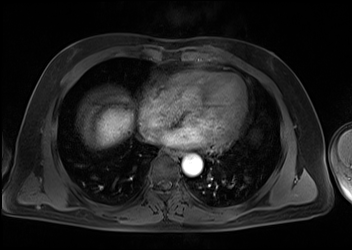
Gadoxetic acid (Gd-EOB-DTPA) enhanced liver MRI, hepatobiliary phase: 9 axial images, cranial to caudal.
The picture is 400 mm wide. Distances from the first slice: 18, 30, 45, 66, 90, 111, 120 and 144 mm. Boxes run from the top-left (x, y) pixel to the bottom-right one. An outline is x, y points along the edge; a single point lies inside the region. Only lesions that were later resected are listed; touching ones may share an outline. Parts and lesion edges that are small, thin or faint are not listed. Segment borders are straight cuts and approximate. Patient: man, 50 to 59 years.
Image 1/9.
Shows segment 8.
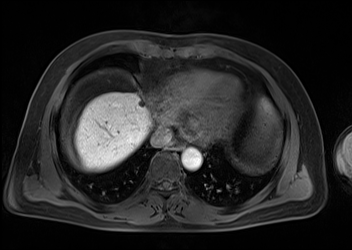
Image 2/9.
Shows segments 4, 7 and 8.
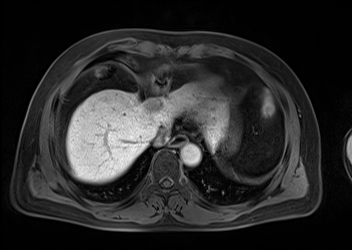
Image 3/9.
Shows segments 2, 4, 7 and 8. Hepatic lesion at (144, 97) to (163, 111), in segments 2 and 4, measuring 23 mm on this slice, hypointense to the surrounding liver.
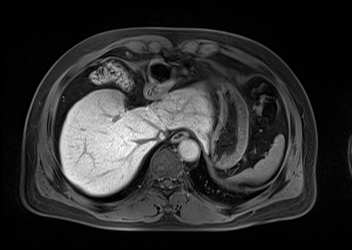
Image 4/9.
Shows segments 3, 4, 7 and 8.
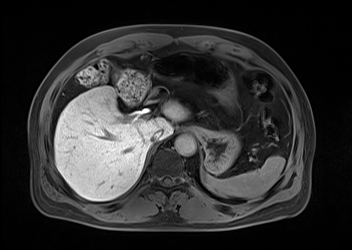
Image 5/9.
Shows segments 1, 3, 5 and 6.
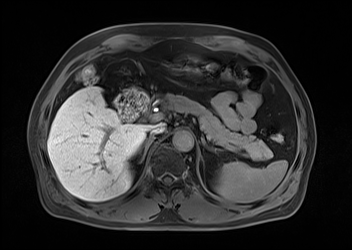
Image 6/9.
Shows segments 1, 5 and 6.
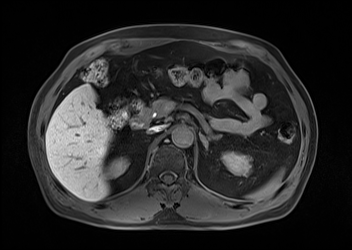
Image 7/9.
Shows segments 5 and 6.
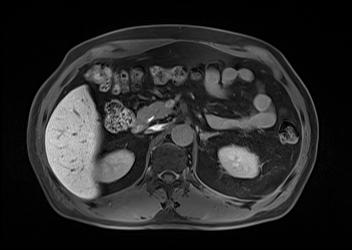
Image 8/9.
Shows segments 5 and 6.
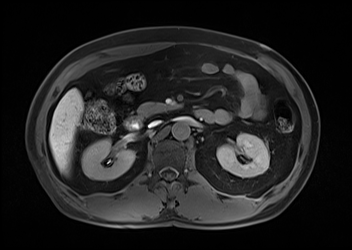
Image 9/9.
Shows the liver.
Summary: hepatic lesion in segment 4, partly also segment 2, up to 23 mm across; later resected. Pathology after resection: hepatocellular carcinoma. Non-tumoral liver on pathology: fibrosis or cirrhosis.